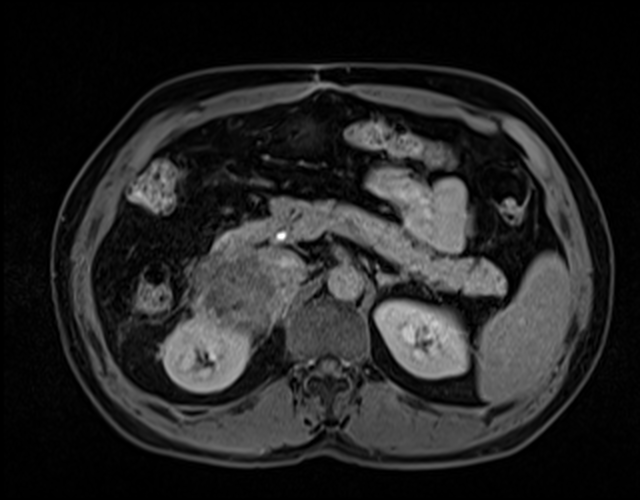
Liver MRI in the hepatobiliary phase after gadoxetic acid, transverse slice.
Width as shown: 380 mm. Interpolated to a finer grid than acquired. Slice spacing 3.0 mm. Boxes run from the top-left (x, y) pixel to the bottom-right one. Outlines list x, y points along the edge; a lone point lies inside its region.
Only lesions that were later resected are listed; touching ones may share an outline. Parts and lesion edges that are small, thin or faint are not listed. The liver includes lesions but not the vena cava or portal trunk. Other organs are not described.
The spleen is seen at outline 546,256 557,258 567,282 567,313 561,335 539,377 523,393 509,399 486,399 480,393 478,381 480,336 484,335 490,320 514,305 514,300 522,293 528,270. The right back muscle group (paraspinal) occupies outline 282,382 291,390 296,406 304,396 311,396 321,408 321,421 309,430 307,441 299,445 282,443 263,453 234,453 202,445 184,435 184,424 223,424 243,416 266,397 270,388. The left back muscle group (paraspinal) is seen at outline 372,382 381,382 414,412 421,410 432,418 477,418 485,429 443,453 404,455 364,445 346,429 350,414 341,421 334,419 334,408 340,394 347,396 350,406 357,404 362,390. The focal liver lesion occupies outline 230,236 243,238 256,250 271,248 293,256 301,264 301,273 291,293 281,300 275,317 267,322 265,329 256,331 255,335 220,329 204,321 186,301 194,264 211,254 222,240, longest diameter 72 mm here.